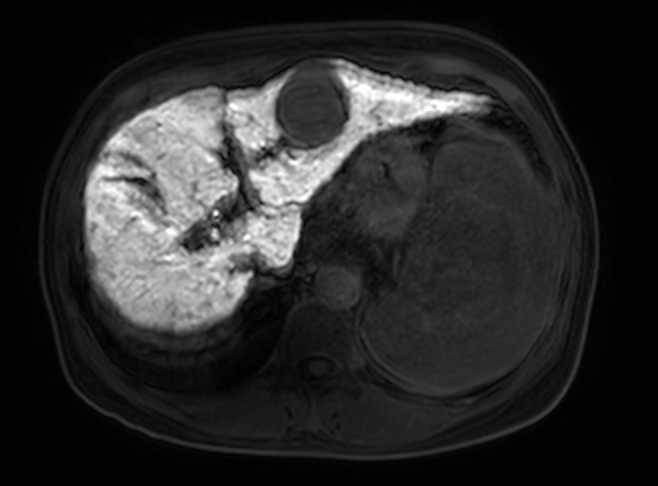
Hepatobiliary-phase MRI of the liver with Gd-EOB-DTPA, transverse slice.
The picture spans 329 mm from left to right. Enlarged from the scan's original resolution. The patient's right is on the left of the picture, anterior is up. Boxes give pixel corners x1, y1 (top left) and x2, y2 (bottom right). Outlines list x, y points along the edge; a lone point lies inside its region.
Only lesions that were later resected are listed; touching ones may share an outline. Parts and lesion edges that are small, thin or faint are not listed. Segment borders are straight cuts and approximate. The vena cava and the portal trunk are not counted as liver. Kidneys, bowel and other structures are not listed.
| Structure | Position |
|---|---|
| liver | outline 314,58 339,58 436,92 487,96 495,109 448,113 360,141 331,179 289,204 301,212 291,261 233,258 234,270 253,275 227,317 150,327 122,315 90,267 84,180 111,180 160,218 164,204 158,176 127,151 106,151 110,140 162,102 200,90 255,90 |
| spleen | x1=364 y1=140 x2=557 y2=387 |
| right back muscle group (paraspinal) | x1=182 y1=390 x2=307 y2=431 |
| left back muscle group (paraspinal) | x1=320 y1=382 x2=443 y2=439 |
| hepatic lesion | x1=276 y1=60 x2=349 y2=149; located in segment III; longest diameter 46 mm here; darker than the surrounding parenchyma |